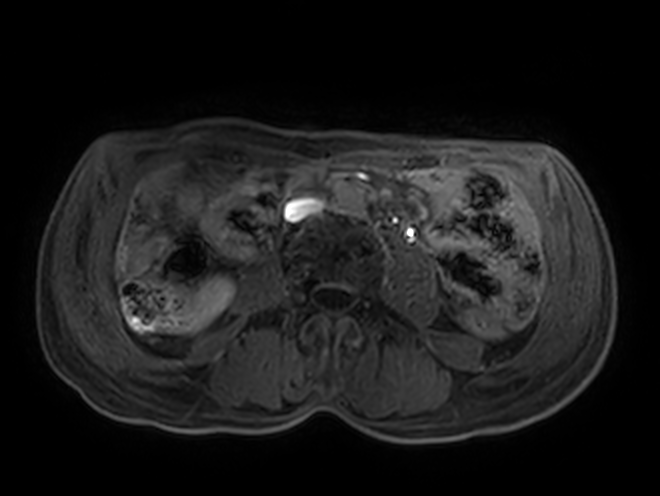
Gadoxetic acid (Gd-EOB-DTPA) enhanced liver MRI, hepatobiliary phase, axial slice.
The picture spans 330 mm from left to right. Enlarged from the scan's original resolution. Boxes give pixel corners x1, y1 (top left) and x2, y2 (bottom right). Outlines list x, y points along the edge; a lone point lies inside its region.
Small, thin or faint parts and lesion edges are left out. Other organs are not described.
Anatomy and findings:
- Right back muscle group (paraspinal): outline 264,332 277,332 280,350 295,342 303,385 291,377 289,385 307,388 309,395 301,401 280,395 277,407 251,399 230,405 212,391 212,372 232,340 243,350 246,334
- Left back muscle group (paraspinal): outline 372,346 379,348 380,372 388,348 431,356 437,369 447,372 445,399 415,413 405,409 385,415 364,413 350,396 356,393 360,364